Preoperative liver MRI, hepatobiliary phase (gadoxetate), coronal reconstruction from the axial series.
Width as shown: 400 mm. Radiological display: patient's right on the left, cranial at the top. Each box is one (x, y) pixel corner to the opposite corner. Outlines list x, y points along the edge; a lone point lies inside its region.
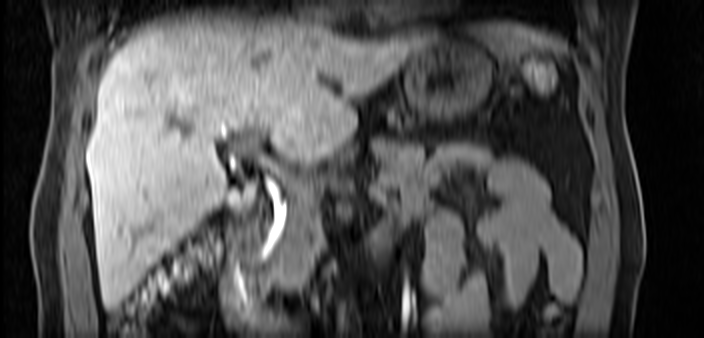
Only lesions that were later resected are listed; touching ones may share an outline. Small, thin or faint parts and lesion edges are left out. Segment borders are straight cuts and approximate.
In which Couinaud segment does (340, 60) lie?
Segment 2.
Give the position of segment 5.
(86, 127) to (237, 311).
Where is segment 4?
Outline 264,11 311,16 305,72 297,73 291,83 285,85 267,120 264,120.
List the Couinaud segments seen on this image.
Segments 1, 2, 3, 4, 5 and 8.
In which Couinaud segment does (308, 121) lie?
Segment 1.